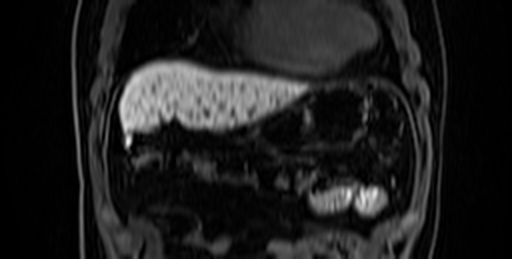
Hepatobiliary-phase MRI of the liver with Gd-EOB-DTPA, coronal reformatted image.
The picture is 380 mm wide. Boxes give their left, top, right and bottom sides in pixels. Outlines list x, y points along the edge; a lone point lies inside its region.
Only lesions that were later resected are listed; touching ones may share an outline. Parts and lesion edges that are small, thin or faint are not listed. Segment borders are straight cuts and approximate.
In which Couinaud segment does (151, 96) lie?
Segment 4.
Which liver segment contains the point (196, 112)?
Segment 3.
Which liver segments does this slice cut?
Segments 2, 3 and 4.
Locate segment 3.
left=176, top=97, right=293, bottom=128.
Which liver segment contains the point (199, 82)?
Segment 2.